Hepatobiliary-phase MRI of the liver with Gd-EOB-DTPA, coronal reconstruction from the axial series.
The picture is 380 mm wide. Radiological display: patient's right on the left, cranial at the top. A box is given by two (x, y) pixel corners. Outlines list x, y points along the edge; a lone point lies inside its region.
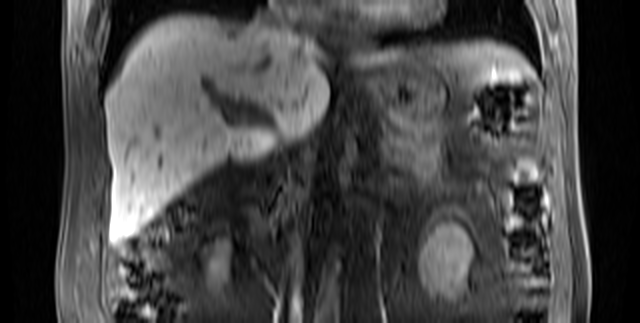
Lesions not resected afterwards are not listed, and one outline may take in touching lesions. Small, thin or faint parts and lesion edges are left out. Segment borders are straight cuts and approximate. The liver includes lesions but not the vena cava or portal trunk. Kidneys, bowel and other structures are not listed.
{"liver": "box (106, 10)-(329, 246) and point (375, 57)"}
No resected lesion lies on this slice.